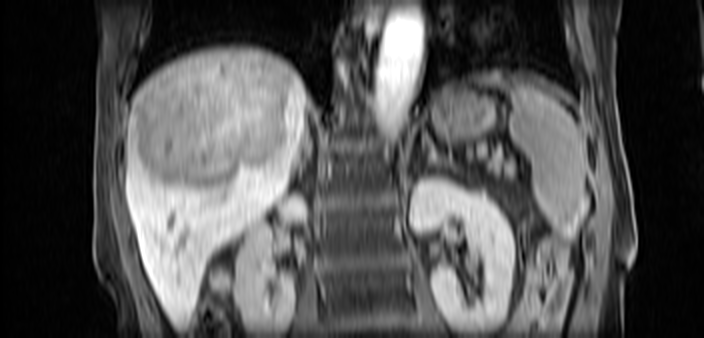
Gd-EOB-DTPA MRI, hepatobiliary phase, before liver resection, coronal reformatted image.
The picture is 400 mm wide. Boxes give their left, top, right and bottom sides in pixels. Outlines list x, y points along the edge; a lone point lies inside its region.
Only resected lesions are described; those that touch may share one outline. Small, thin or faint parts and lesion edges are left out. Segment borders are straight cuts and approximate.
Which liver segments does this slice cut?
Segments V, VI, VII and VIII.
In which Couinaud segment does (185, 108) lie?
Segment VIII (right anterior section, superior).
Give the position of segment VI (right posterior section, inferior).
Outline (230, 153) (293, 154) (281, 194) (262, 216) (249, 221) (234, 237) (230, 236).
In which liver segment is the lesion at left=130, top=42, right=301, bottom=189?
Segments V, VII and VIII.
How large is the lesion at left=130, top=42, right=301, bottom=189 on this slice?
About 100 mm.
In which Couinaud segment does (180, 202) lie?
Segment V (right anterior section, inferior).
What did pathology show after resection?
Hepatocellular carcinoma.